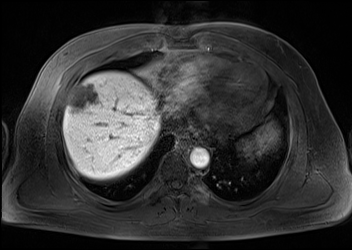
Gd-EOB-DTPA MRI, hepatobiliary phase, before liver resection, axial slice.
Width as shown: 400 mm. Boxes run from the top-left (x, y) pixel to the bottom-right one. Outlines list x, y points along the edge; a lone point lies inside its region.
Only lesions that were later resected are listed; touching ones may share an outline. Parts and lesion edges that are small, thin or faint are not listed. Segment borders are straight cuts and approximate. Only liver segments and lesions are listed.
On this slice:
- Segment IV: outline 107,72 125,74 136,80 151,97 155,105 158,118 155,119 151,116 148,116 81,84 91,76
- Segment VII: outline 151,136 155,136 155,140 150,147 131,166 115,176 92,177 86,175 75,166 70,156 72,151 90,149 93,147 116,144
- Segment VIII: outline 79,84 148,117 153,118 158,123 156,133 150,136 70,151 67,147 63,132 63,118 69,95 72,89
- Lesion: (67, 83) to (98, 114); in segment VIII; measuring 42 mm on this slice; hypointense relative to the liver